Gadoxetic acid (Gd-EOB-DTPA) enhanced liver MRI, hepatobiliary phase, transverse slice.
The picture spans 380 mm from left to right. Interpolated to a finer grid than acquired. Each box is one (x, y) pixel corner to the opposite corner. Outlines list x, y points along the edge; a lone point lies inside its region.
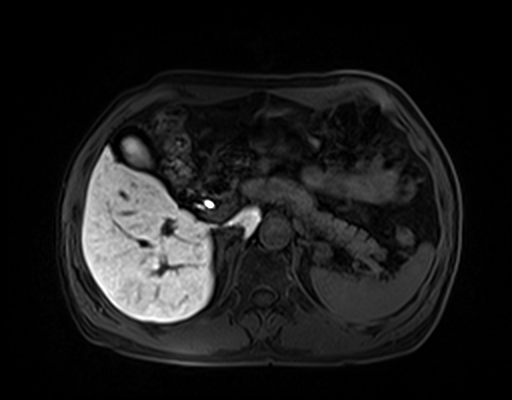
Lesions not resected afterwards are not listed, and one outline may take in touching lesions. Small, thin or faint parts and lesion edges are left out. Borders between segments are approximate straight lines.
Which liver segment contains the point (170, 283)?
Segment VI (right posterior section, inferior).
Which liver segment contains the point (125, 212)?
Segment V (right anterior section, inferior).
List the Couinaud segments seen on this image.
Segments I, V and VI.